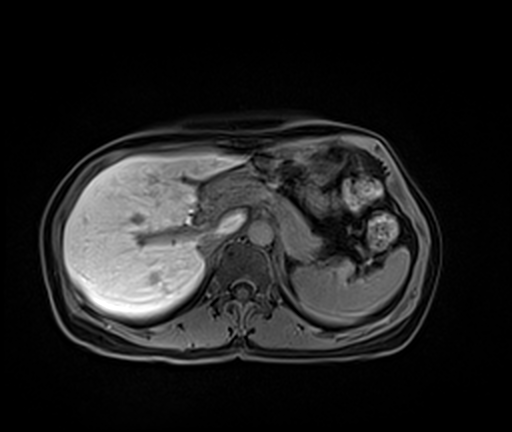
Liver MRI in the hepatobiliary phase after gadoxetic acid, axial image.
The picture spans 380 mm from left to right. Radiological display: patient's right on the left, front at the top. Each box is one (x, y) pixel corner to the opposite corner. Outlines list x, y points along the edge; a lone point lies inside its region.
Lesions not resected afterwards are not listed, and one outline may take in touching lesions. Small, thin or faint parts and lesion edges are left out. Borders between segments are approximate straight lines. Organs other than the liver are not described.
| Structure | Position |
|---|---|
| segment I | (216, 214) to (243, 235) |
| segment III | (184, 154) to (243, 179) |
| segment IV | outline 134,156 183,156 181,181 193,192 191,209 183,221 178,221 162,211 139,189 112,169 114,164 |
| segment VII | (66, 248) to (203, 313) |
| segment VIII | outline 108,168 127,180 154,206 179,222 161,231 148,233 143,238 144,242 193,242 195,247 131,255 66,257 66,224 90,182 |
| hepatic lesion | (148, 174) to (157, 185); in segment IV; longest diameter 9 mm here; hypointense to the surrounding liver |